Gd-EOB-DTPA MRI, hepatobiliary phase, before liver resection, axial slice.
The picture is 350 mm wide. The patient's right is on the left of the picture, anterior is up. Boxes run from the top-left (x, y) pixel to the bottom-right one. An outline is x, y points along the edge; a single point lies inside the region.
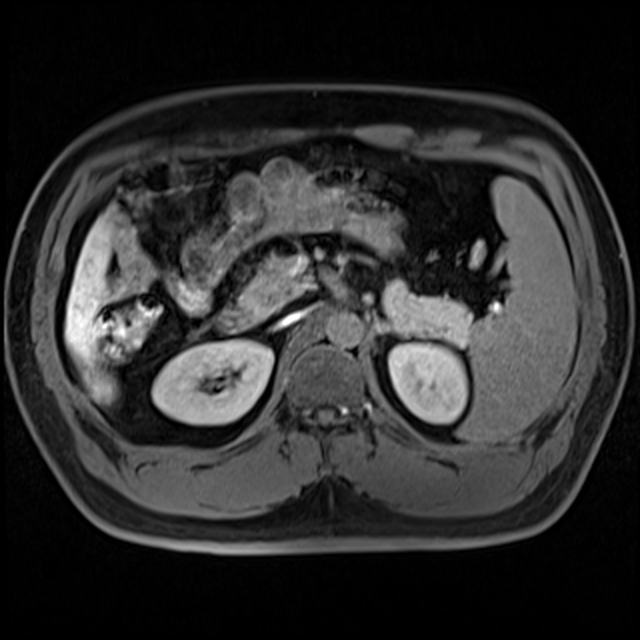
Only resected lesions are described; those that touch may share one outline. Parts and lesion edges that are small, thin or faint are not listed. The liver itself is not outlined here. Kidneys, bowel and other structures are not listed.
{"spleen": "outline 504,176 535,198 561,242 573,298 573,349 557,391 533,417 499,437 472,439 460,433 474,405 472,334 482,322 500,317 512,293 512,238 494,205 494,182", "right paraspinal musculature": "outline 268,434 279,440 286,458 292,451 290,440 296,436 311,440 317,448 317,479 302,485 299,495 272,503 269,511 251,517 208,517 152,509 132,497 136,474 146,464 211,470", "left paraspinal musculature": "outline 344,438 355,438 372,452 389,438 456,472 480,460 517,458 525,476 525,495 505,509 471,517 420,517 390,511 381,499 372,499 365,489 356,493 353,481 336,475 336,444"}